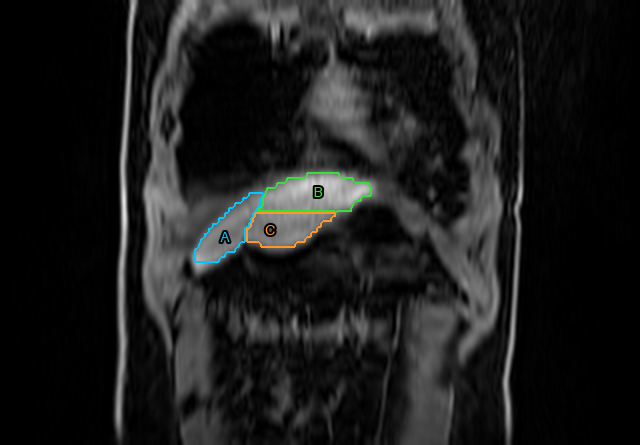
Gadoxetic acid (Gd-EOB-DTPA) enhanced liver MRI, hepatobiliary phase, coronal reformatted image, with lettered outlines.
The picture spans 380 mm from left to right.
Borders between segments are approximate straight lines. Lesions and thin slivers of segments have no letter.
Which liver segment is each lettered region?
A: segment IV (left medial section)
B: segment II (left lateral section, superior)
C: segment III (left lateral section, inferior)